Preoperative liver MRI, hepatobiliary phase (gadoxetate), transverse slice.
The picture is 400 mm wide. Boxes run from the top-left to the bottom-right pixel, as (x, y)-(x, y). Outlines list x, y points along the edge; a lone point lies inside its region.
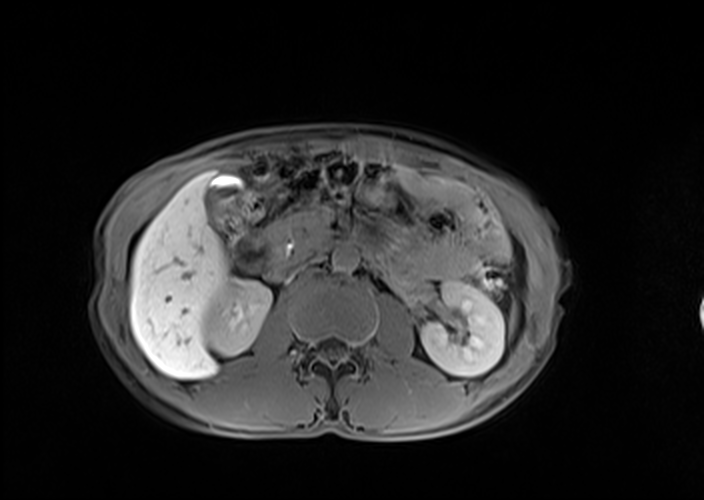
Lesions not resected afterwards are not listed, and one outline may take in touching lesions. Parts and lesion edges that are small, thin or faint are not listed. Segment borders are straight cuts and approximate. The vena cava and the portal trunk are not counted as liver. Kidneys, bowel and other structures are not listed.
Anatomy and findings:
- Liver: (132, 170)-(223, 377)
- Spleen: (510, 298)-(519, 341)
- Right paraspinal musculature: (278, 402)
- Left paraspinal musculature: (338, 374)-(463, 431)
No lesion that was later resected is cut by this slice.